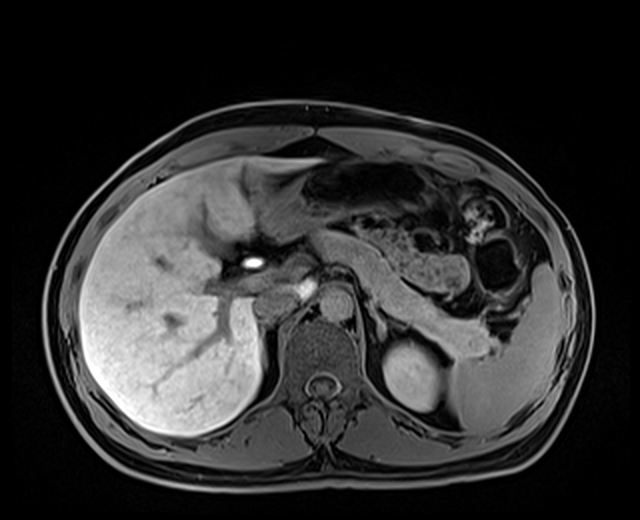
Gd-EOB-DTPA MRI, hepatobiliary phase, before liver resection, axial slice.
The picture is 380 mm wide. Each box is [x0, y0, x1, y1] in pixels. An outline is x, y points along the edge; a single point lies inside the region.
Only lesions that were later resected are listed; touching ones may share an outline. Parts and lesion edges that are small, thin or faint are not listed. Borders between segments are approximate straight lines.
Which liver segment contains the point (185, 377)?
Segment 6.
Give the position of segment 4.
Outline 228,158 243,158 245,162 239,189 251,208 253,218 251,231 245,237 224,237 205,219 186,227 140,197 182,172.
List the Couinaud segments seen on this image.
Segments 1, 3, 4, 5 and 6.
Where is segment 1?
Outline 304,280 311,280 315,284 315,287 313,288 313,291 309,297 300,297 294,289 296,284 299,284.